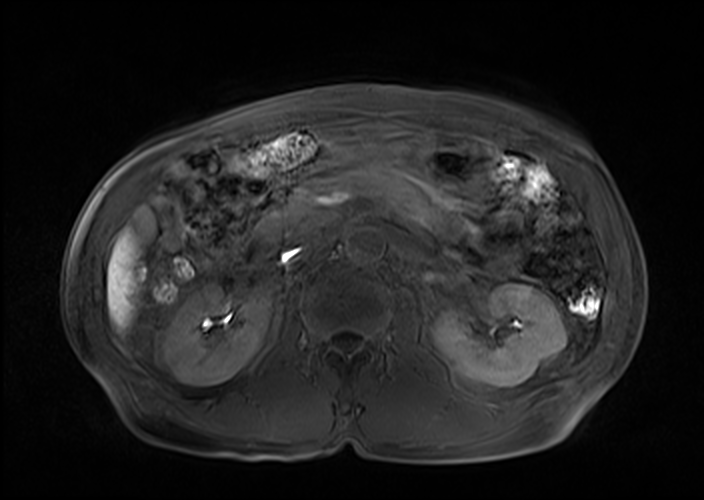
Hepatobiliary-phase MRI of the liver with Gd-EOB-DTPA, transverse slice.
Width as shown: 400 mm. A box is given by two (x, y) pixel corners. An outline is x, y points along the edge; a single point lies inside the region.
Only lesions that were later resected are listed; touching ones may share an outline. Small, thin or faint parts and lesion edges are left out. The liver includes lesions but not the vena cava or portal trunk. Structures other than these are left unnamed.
Liver: outline (128, 226) (133, 226) (139, 252) (135, 282) (137, 301) (129, 329) (118, 331) (110, 319) (108, 307) (108, 260) (118, 234). The right paraspinal musculature is seen at outline (286, 368) (297, 370) (308, 380) (315, 380) (326, 370) (337, 376) (339, 385) (331, 404) (331, 427) (325, 435) (283, 441) (256, 439) (226, 433) (208, 423) (208, 414) (228, 396) (234, 392) (243, 396) (252, 386) (281, 374). The left paraspinal musculature occupies outline (400, 368) (449, 390) (456, 398) (481, 404) (493, 414) (493, 427) (473, 437) (447, 443) (394, 443) (370, 437) (360, 423) (364, 406) (356, 391) (356, 380) (364, 370) (369, 370) (378, 380) (387, 380).
No resected lesion lies on this slice.